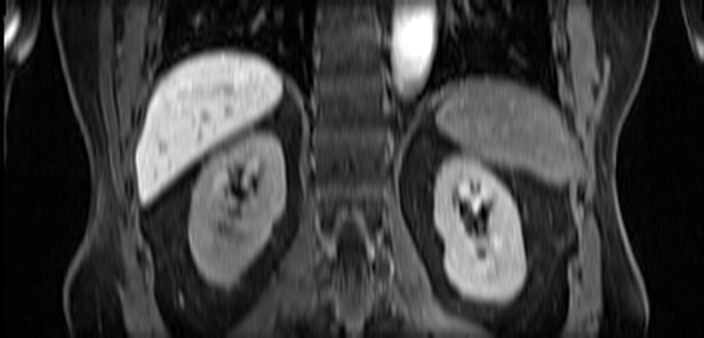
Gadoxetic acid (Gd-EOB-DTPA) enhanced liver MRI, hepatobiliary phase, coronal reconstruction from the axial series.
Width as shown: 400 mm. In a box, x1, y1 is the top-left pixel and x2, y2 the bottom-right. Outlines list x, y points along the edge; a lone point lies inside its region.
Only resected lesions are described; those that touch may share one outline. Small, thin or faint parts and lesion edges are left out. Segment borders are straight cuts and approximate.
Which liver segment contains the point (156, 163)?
S6.
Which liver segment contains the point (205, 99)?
S7.
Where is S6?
Outline 137,142 215,143 215,146 187,163 185,172 170,179 167,188 159,189 148,205 141,205 136,172.
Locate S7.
x1=138 y1=53 x2=281 y2=142.
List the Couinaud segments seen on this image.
S6 and S7.